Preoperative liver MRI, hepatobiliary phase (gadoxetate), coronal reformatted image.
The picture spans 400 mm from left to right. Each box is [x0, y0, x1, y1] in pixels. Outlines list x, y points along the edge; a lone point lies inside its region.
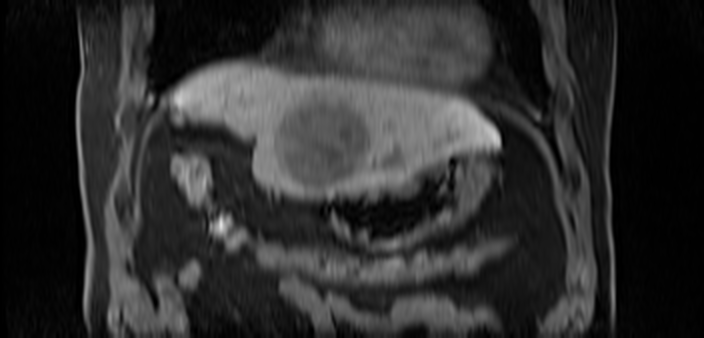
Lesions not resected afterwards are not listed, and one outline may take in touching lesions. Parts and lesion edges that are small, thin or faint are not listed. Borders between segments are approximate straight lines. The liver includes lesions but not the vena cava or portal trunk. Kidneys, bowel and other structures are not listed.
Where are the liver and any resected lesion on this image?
The liver lies at outline 221,63 250,63 253,69 318,74 321,79 429,85 443,95 472,100 499,133 501,146 421,168 414,179 401,180 402,189 341,189 339,194 313,194 310,200 288,199 254,178 257,132 241,136 230,126 186,120 168,98 187,79. The hepatic lesion occupies outline 299,90 338,90 343,104 363,117 363,162 355,165 338,189 305,189 297,179 289,179 278,167 280,159 274,146 274,133 282,112 302,104 298,98, in S3, partly also S2, 61 mm across on this slice, hypointense relative to the liver.